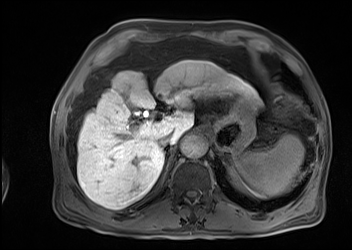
Liver MRI in the hepatobiliary phase after gadoxetic acid, transverse slice.
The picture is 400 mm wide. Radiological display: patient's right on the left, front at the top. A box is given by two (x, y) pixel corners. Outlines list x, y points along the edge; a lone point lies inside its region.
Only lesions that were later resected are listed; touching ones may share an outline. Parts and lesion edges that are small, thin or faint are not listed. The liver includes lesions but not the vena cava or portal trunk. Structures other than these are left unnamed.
The liver is seen at (77, 71)-(193, 208) and (154, 60)-(258, 104). The spleen lies at (236, 136)-(303, 193).
This slice passes through no resected lesion.